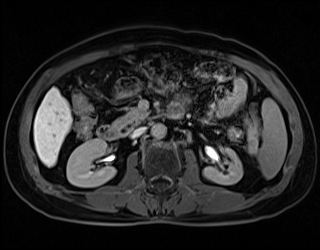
Preoperative liver MRI, hepatobiliary phase (gadoxetate), transverse slice.
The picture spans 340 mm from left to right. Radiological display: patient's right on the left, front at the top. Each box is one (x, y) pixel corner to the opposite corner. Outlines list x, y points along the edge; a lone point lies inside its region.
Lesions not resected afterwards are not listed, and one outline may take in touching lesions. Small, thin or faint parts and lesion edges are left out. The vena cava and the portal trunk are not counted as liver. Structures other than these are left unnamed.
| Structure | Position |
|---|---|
| liver | outline 52,88 55,88 66,101 70,111 71,122 62,139 54,163 48,166 38,154 34,133 38,109 46,94 |
| spleen | outline 267,99 274,103 281,116 285,137 285,151 282,161 276,172 270,177 267,177 264,174 259,158 264,133 263,104 |
| right paraspinal muscle group | outline 97,193 107,193 116,198 137,194 142,200 153,200 155,210 151,212 148,208 146,215 133,212 126,205 115,206 115,209 111,210 98,209 88,204 86,199 87,194 |
| left paraspinal muscle group | outline 183,189 197,196 231,193 240,196 241,202 234,208 222,212 203,212 201,210 198,212 196,207 190,212 181,213 177,216 174,215 172,209 168,214 168,209 164,209 164,204 |
No resected lesion lies on this slice.